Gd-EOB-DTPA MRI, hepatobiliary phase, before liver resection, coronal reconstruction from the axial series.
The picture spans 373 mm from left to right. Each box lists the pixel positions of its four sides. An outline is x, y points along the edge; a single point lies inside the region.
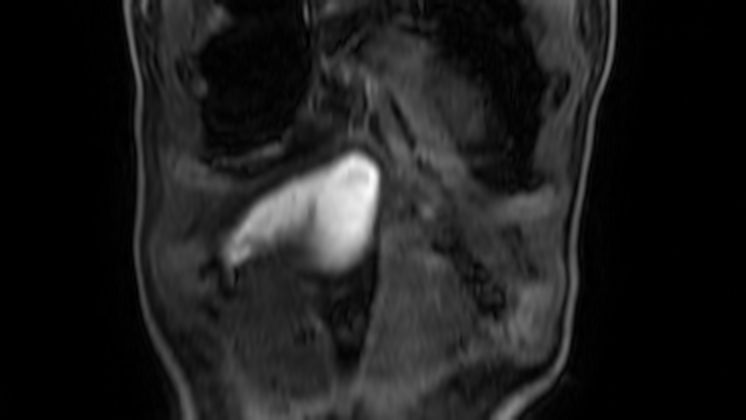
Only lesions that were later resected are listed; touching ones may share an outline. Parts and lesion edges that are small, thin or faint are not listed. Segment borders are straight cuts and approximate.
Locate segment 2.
Outline (351, 152) (375, 153) (383, 169) (377, 173) (381, 181) (379, 187) (296, 187) (296, 176) (304, 176) (307, 172) (336, 172) (336, 161).
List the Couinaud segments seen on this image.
Segments 2, 3 and 4.
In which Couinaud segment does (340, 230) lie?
Segment 3.
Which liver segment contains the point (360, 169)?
Segment 2.
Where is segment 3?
Box left=288, top=188, right=385, bottom=275.